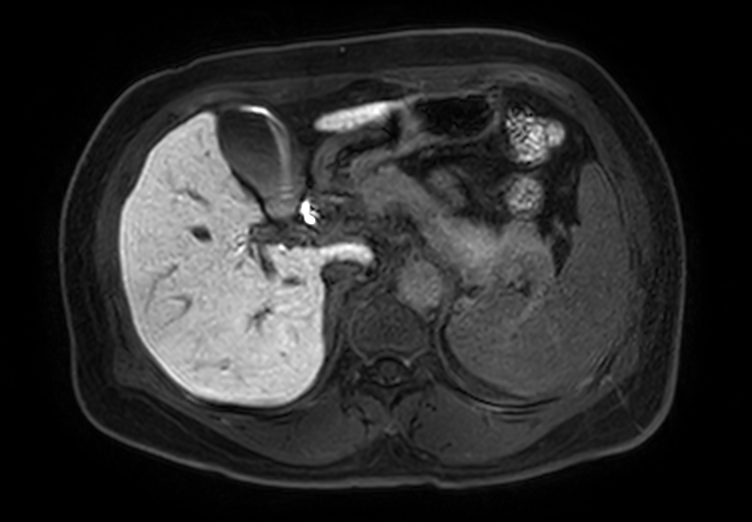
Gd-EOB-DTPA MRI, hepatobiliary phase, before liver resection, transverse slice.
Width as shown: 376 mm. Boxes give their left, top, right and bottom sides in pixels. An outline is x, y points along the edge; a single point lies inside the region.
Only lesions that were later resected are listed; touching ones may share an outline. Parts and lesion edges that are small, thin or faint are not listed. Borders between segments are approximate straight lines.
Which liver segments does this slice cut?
Segments 1, 3, 5 and 6.
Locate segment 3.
left=318, top=102, right=389, bottom=129.
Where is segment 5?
Outline (200, 114) (213, 118) (217, 143) (231, 175) (261, 212) (243, 236) (247, 253) (265, 266) (266, 252) (274, 246) (321, 250) (325, 254) (319, 268) (321, 281) (122, 273) (120, 218) (148, 154) (170, 132).
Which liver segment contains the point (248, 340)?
Segment 6.